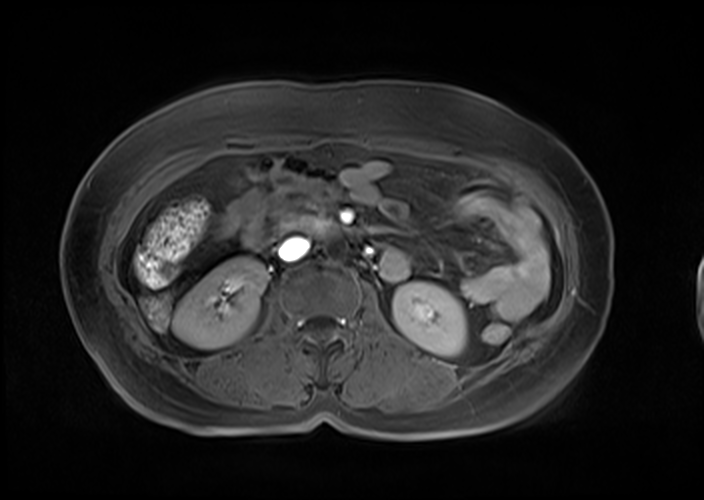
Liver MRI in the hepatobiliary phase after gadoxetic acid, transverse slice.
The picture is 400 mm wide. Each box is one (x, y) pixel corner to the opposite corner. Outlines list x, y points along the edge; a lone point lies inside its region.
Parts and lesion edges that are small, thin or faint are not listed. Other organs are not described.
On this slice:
- Right back muscle group (paraspinal): outline 262,346 283,350 288,356 299,354 313,362 315,375 311,385 305,388 305,399 301,403 250,407 220,399 200,385 198,368 206,360 239,358
- Left back muscle group (paraspinal): outline 368,348 389,348 412,360 445,364 455,370 457,385 449,395 427,407 352,407 344,401 344,388 332,377 332,364 348,354 361,362